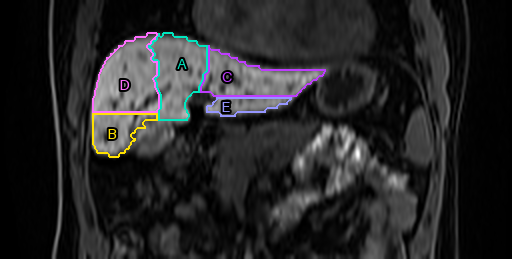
Liver MRI in the hepatobiliary phase after gadoxetic acid, coronal reconstruction from the axial series, with lettered outlines.
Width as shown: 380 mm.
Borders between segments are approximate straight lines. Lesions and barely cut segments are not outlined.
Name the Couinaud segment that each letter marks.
A: Couinaud segment IV
B: Couinaud segment V
C: Couinaud segment II
D: Couinaud segment VIII
E: Couinaud segment III